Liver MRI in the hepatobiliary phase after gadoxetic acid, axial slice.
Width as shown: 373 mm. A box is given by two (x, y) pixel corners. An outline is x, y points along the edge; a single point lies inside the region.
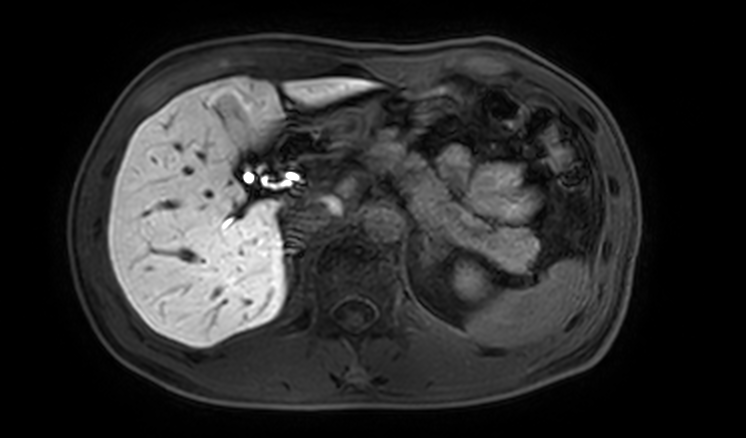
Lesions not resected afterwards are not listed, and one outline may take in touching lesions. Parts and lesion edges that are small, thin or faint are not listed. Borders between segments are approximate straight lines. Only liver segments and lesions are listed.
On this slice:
- Segment I: outline (322, 192) (331, 192) (332, 194) (337, 194) (343, 200) (343, 205) (345, 206) (345, 213) (343, 214) (343, 217) (330, 213) (328, 211) (328, 206) (321, 199) (316, 199) (314, 197) (316, 194) (321, 194)
- Segment III: outline (322, 78) (377, 80) (379, 87) (314, 105) (294, 99) (278, 85) (286, 80)
- Segment IV: outline (236, 76) (267, 80) (275, 88) (285, 117) (274, 119) (265, 131) (260, 131) (233, 93) (216, 91) (209, 105) (223, 120) (235, 159) (158, 113) (180, 92) (206, 82) (227, 82)
- Segment V: outline (156, 112) (235, 160) (229, 175) (249, 197) (229, 215) (239, 222) (254, 200) (273, 204) (277, 210) (279, 253) (112, 267) (110, 204) (114, 176) (130, 136) (138, 124)
- Segment VI: outline (280, 252) (285, 266) (285, 303) (281, 315) (261, 327) (242, 331) (229, 341) (201, 347) (162, 337) (142, 323) (114, 273) (114, 268) (120, 266)
No lesion that was later resected is cut by this slice.